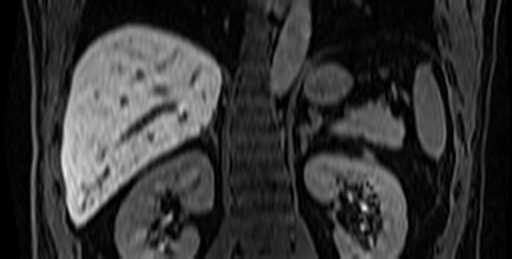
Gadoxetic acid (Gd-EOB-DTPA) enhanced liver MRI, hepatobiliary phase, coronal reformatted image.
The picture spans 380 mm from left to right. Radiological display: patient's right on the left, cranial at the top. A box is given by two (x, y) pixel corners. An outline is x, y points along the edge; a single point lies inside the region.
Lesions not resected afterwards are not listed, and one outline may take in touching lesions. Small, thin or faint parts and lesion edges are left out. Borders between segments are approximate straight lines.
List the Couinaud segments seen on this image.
Segments V, VI, VII and VIII.
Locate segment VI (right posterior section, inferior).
Outline (150, 97) (217, 99) (207, 124) (203, 124) (194, 137) (186, 137) (172, 149) (158, 153) (156, 157) (141, 165) (142, 150) (134, 142) (138, 130) (143, 125) (149, 125) (152, 114) (156, 112) (154, 108) (150, 108).
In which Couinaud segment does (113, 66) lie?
Segment VIII (right anterior section, superior).